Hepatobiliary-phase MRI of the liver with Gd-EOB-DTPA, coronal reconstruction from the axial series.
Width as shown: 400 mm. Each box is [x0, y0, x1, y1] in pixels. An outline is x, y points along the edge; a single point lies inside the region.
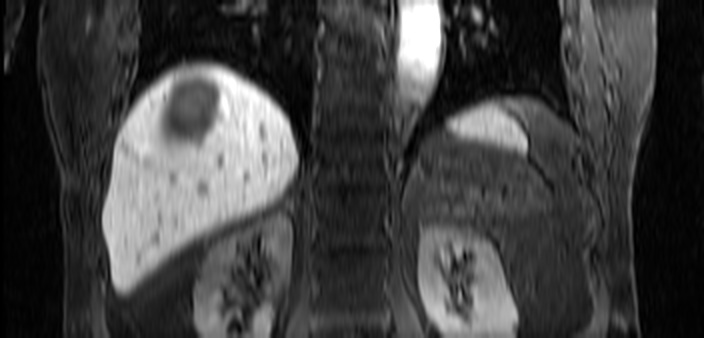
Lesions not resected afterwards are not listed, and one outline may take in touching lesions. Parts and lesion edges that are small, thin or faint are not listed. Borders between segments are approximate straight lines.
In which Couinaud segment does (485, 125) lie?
Couinaud segment II.
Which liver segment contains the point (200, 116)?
Couinaud segment VII.
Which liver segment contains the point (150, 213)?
Couinaud segment VI.
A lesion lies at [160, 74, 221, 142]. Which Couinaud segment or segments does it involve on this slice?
Couinaud segment VII.
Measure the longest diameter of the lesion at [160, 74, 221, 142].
About 47 mm.
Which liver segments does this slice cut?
Couinaud segments II, VI and VII.